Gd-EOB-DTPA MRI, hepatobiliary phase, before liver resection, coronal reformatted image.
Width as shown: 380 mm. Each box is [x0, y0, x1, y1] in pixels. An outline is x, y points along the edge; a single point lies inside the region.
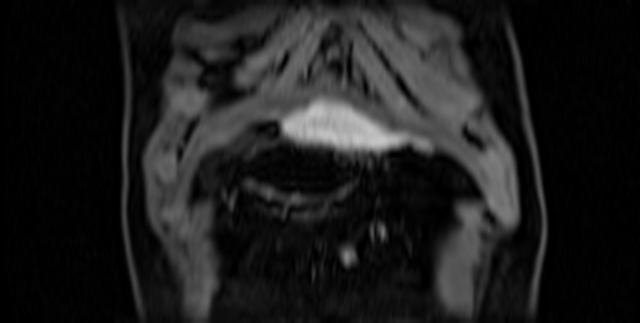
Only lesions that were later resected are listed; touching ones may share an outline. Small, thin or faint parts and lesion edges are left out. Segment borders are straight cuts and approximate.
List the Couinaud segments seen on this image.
Segments II and III.
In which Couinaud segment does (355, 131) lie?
Segment III (left lateral section, inferior).